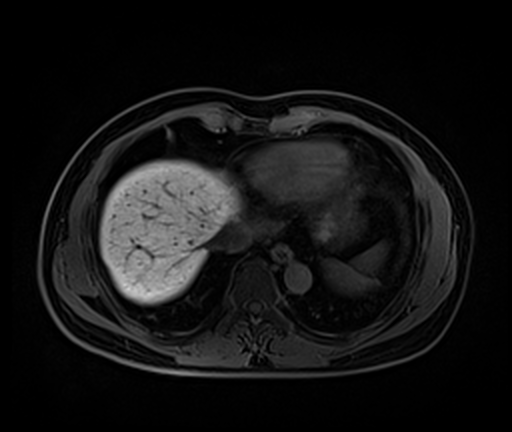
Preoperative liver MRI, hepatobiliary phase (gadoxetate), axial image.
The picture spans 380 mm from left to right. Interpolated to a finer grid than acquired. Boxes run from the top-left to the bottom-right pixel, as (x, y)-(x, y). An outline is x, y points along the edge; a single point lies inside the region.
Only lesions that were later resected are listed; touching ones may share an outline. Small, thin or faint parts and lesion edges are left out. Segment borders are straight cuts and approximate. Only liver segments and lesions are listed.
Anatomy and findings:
- Couinaud segment II: (223, 200)
- Couinaud segment IV: (172, 183)
- Couinaud segment VII: (152, 280)
- Couinaud segment VIII: (133, 228)
No resected lesion lies on this slice.